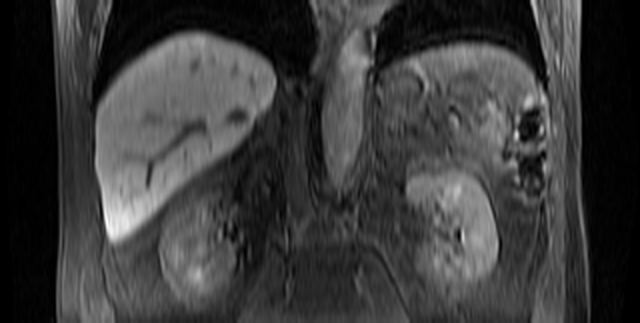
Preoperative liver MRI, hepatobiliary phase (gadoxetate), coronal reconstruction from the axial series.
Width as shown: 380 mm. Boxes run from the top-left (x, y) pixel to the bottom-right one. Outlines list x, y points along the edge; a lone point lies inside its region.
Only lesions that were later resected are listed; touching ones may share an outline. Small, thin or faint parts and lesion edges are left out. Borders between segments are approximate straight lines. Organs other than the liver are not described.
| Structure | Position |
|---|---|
| Couinaud segment VI | outline 103,101 267,101 267,104 253,117 237,145 225,150 210,166 188,176 150,216 126,236 113,241 108,235 102,188 96,170 96,117 |
| Couinaud segment VII | outline 191,30 214,35 216,40 232,40 267,61 273,71 269,99 104,100 120,71 132,61 138,61 163,40 188,35 |
No lesion that was later resected is cut by this slice.